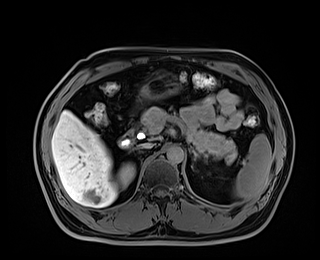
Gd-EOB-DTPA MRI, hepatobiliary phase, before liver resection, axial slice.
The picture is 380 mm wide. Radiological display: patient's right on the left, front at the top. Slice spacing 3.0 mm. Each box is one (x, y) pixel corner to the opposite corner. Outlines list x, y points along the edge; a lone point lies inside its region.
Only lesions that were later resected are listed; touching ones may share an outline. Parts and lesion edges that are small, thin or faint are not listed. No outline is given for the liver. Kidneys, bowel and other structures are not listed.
The spleen occupies (237, 135) to (269, 197). The focal liver lesion occupies (83, 187) to (104, 204), 28 mm across on this slice.